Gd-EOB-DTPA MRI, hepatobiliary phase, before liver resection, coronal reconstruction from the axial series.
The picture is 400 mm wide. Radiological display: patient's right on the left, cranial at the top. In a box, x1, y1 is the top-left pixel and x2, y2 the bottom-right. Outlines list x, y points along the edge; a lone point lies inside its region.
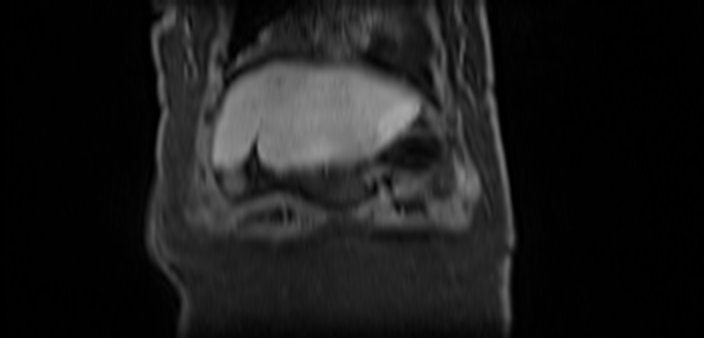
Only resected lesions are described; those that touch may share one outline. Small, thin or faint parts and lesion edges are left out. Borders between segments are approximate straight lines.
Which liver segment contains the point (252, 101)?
S4.
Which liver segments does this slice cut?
S2, S3 and S4.
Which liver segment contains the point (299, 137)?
S3.